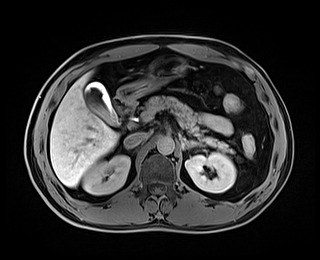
Gd-EOB-DTPA MRI, hepatobiliary phase, before liver resection, axial slice.
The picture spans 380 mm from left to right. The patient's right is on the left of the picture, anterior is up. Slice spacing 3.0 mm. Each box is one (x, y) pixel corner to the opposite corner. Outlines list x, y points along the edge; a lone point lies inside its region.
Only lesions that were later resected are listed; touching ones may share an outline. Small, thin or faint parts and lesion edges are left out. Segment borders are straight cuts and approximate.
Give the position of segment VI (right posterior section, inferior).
Outline 109,148 110,148 100,155 82,173 76,184 72,186 69,186 61,181 52,165 51,156.
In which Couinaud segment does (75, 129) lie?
Segment V (right anterior section, inferior).
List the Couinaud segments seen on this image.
Segments IV, V and VI.
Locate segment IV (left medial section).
Outline 87,73 89,73 89,76 88,77 87,80 85,82 85,83 82,86 82,87 79,86 77,84 75,83 81,77 82,77 85,74 86,74.